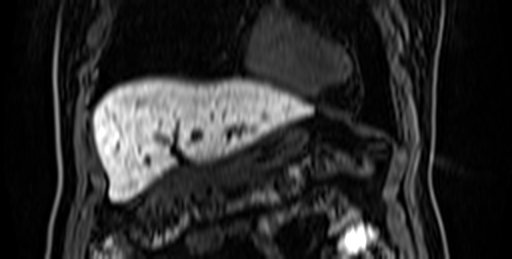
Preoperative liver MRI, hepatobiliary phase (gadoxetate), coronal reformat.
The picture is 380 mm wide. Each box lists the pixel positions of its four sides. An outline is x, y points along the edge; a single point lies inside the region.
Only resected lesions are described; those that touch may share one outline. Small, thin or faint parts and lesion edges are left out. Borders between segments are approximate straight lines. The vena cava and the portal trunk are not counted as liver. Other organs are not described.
Liver: outline (149, 77) (196, 81) (199, 85) (216, 85) (219, 81) (264, 81) (275, 89) (292, 93) (306, 105) (312, 105) (313, 112) (277, 124) (246, 145) (208, 161) (187, 157) (180, 148) (178, 134) (174, 133) (169, 142) (169, 152) (175, 159) (173, 164) (131, 197) (110, 197) (108, 171) (96, 144) (94, 114) (113, 89) (133, 81) (146, 81).